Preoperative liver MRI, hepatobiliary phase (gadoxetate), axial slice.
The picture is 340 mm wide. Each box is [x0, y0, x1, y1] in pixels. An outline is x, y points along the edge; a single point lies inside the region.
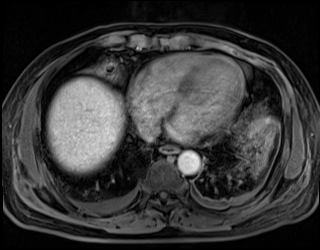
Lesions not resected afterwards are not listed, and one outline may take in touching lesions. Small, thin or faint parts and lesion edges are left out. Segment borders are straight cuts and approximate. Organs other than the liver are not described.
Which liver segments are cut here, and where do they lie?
Segment IV occupies outline 82,78 98,82 115,97 120,107 122,120 120,124 61,89 68,83. Segment VII lies at outline 110,142 114,143 110,152 94,167 83,171 69,169 64,166 57,158 53,149 53,146 57,145. Segment VIII: outline 60,90 119,124 120,129 115,142 52,145 49,136 49,113 53,101.
No resected lesion lies on this slice.